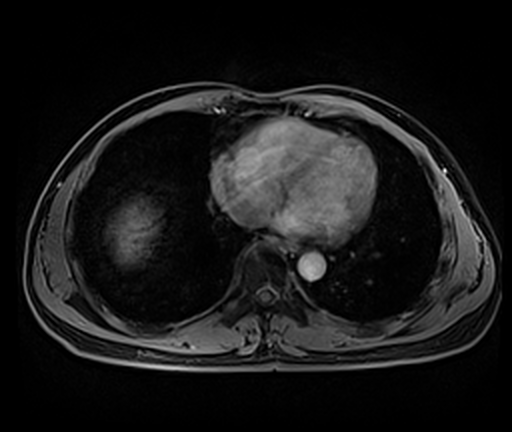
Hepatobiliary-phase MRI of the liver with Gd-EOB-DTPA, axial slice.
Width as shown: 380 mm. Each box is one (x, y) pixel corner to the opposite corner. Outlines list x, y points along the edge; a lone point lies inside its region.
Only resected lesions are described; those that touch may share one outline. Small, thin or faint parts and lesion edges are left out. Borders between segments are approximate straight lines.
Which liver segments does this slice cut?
Couinaud segment VIII.
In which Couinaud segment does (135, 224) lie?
Couinaud segment VIII.